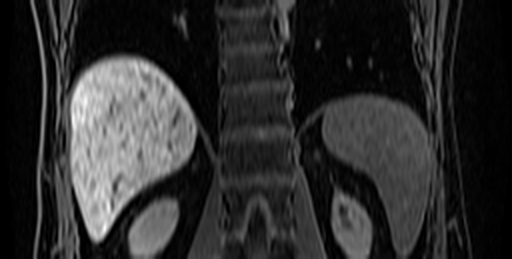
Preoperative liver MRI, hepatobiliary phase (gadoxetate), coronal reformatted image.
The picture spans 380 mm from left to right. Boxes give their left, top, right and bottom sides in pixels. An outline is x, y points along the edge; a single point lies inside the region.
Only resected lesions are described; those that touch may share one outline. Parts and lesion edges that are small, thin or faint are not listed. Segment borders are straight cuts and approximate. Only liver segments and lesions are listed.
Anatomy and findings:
- Segment 6: left=72, top=121, right=195, bottom=242
- Segment 7: left=72, top=57, right=193, bottom=120